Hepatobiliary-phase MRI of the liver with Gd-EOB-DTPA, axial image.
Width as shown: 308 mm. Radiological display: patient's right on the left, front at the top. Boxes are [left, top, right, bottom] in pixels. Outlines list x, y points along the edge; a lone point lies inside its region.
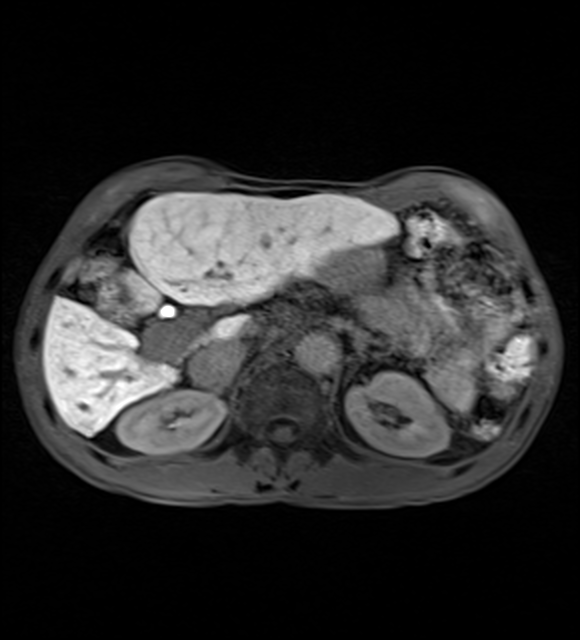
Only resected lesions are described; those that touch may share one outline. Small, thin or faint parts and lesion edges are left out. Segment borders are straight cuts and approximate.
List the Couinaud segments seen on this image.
Segments I, III, IV, V and VI.
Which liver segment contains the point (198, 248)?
Segment III.